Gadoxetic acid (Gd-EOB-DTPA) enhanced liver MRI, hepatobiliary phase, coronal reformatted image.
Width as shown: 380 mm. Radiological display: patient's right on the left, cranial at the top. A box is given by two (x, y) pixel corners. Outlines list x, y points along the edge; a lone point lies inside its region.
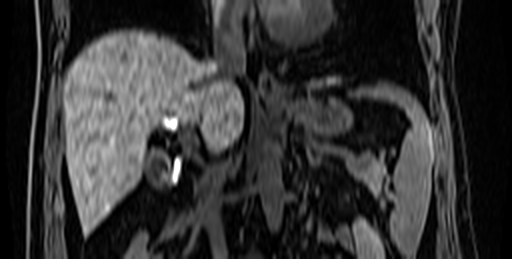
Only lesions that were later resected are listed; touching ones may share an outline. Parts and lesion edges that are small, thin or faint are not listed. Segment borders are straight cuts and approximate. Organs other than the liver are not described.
{"segment I": "outline (225, 77) (237, 86) (243, 98) (243, 128) (230, 145) (226, 145) (224, 149) (213, 149) (211, 145) (206, 144) (202, 136) (198, 113) (216, 91) (218, 82)", "segment IV": "outline (204, 65) (215, 65) (215, 71) (219, 80) (217, 82) (217, 87) (215, 91) (207, 98) (205, 104) (201, 106) (198, 112) (198, 106) (200, 104) (202, 90) (206, 83) (206, 74) (204, 71)", "segment V": "outline (66, 121) (155, 122) (145, 138) (139, 180) (133, 189) (129, 189) (107, 211) (104, 218) (99, 219) (88, 234) (82, 229) (68, 172)", "segment VIII": "outline (119, 28) (160, 32) (185, 49) (193, 61) (203, 65) (205, 83) (193, 120) (184, 120) (182, 116) (156, 121) (66, 120) (64, 90) (76, 57) (93, 40) (99, 40) (105, 32) (117, 32)"}
This slice passes through no resected lesion.